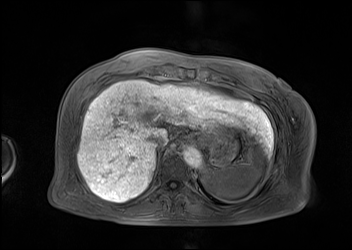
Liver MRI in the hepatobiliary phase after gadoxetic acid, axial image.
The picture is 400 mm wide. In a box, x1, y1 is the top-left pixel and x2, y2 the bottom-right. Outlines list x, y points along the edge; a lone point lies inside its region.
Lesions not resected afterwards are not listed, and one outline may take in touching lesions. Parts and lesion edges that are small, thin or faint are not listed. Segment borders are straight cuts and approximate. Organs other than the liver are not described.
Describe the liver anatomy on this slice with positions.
Segment I is seen at x1=154 y1=128 x2=167 y2=141. Segment II: outline 156,86 193,88 257,104 267,115 273,131 274,140 270,155 267,154 263,144 253,132 232,123 191,127 183,124 176,126 166,121 160,122. Segment IV lies at outline 126,79 143,80 144,82 155,85 159,120 158,127 153,128 96,97 107,87. Segment VII lies at outline 151,138 152,138 154,151 156,152 156,161 154,162 150,180 144,191 134,197 121,200 120,202 104,198 92,191 77,164 78,155. Segment VIII: outline 95,98 154,129 154,136 77,155 78,149 80,148 84,117 90,103.